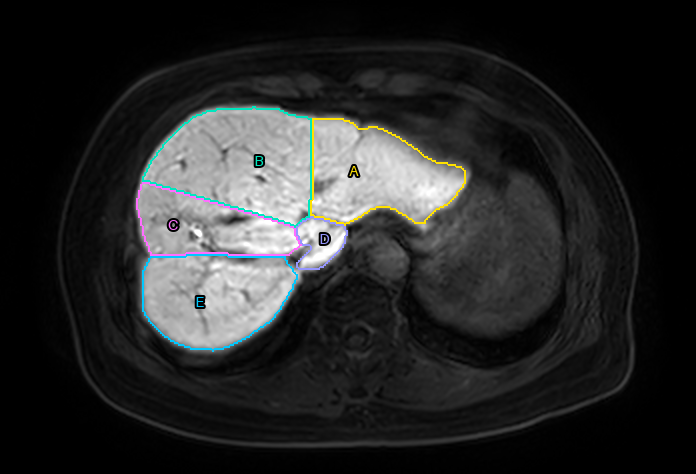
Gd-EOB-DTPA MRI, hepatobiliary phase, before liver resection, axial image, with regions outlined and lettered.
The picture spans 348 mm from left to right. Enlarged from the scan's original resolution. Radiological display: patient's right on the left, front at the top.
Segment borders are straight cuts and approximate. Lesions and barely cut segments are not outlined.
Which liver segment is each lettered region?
A: segment II (left lateral section, superior)
B: segment IV (left medial section)
C: segment VIII (right anterior section, superior)
D: segment I (caudate lobe)
E: segment VII (right posterior section, superior)